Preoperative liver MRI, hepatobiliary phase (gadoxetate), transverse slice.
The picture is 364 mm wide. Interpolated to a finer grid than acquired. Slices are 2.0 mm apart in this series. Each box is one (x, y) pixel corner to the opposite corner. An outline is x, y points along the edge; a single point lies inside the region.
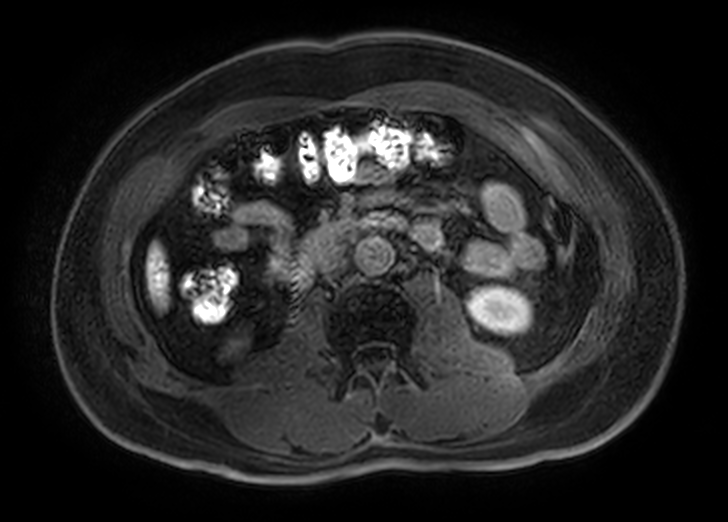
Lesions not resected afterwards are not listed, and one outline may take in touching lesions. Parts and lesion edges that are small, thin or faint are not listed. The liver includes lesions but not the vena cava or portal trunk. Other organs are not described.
The liver lies at outline 152,246 157,246 161,250 163,254 163,263 165,264 165,275 167,277 165,278 165,297 163,298 163,303 158,303 150,291 148,256 150,255. The right paraspinal muscle group lies at outline 290,388 317,388 330,404 343,402 352,390 369,394 371,409 357,439 341,453 312,453 288,441 287,453 274,455 230,433 224,410 232,400. The left paraspinal muscle group occupies outline 450,378 521,382 525,396 523,417 507,431 483,441 461,433 418,441 403,429 394,429 382,407 384,392 390,388 427,390 428,382.
No lesion that was later resected is cut by this slice.